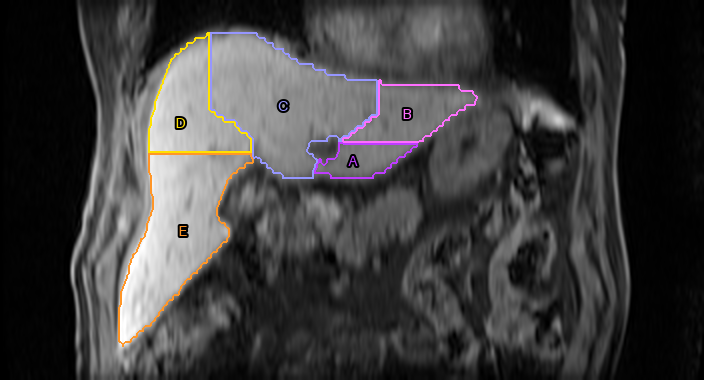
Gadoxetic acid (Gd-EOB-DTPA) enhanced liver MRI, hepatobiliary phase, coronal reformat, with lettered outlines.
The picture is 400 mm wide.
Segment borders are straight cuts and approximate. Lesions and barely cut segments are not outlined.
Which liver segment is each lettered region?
A: segment 3
B: segment 2
C: segment 4
D: segment 8
E: segment 5